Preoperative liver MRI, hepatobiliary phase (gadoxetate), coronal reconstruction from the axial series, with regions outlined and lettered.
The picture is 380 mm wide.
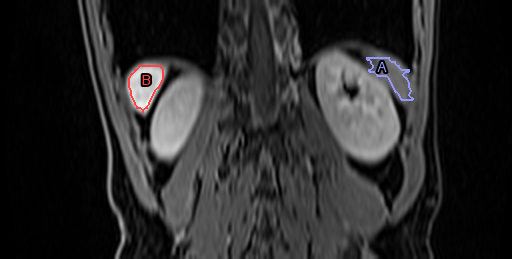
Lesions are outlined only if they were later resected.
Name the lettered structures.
A: spleen
B: liver